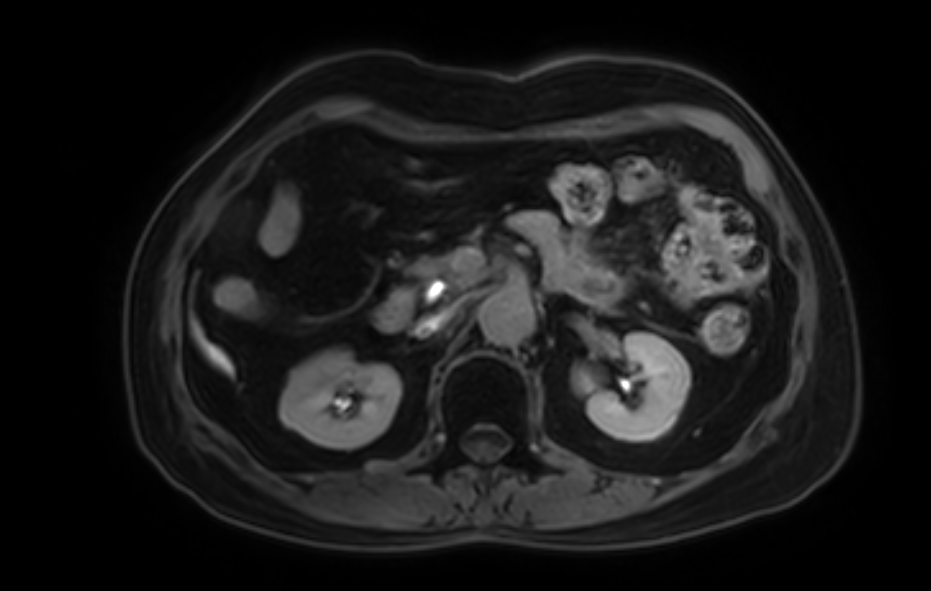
Gd-EOB-DTPA MRI, hepatobiliary phase, before liver resection, transverse slice.
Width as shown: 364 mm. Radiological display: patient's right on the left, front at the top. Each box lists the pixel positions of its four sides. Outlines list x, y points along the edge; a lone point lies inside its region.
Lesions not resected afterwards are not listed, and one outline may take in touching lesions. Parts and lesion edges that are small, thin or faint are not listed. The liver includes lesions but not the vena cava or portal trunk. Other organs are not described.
The liver is seen at outline (190, 314) (197, 328) (200, 330) (209, 344) (217, 344) (225, 350) (227, 359) (235, 370) (233, 376) (229, 377) (229, 373) (224, 367) (211, 360) (207, 353) (203, 350) (200, 341) (191, 333) (188, 326) (188, 317).
This slice passes through no resected lesion.